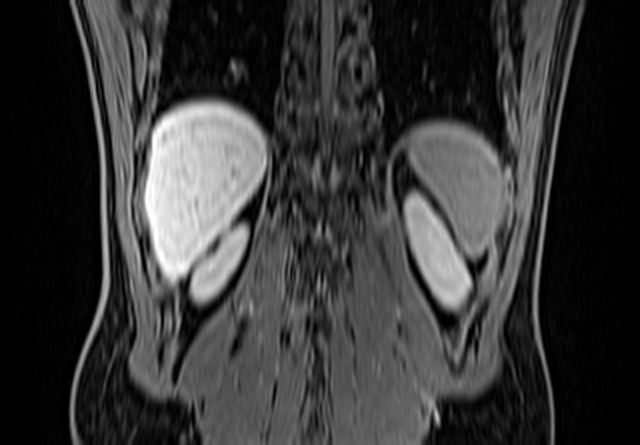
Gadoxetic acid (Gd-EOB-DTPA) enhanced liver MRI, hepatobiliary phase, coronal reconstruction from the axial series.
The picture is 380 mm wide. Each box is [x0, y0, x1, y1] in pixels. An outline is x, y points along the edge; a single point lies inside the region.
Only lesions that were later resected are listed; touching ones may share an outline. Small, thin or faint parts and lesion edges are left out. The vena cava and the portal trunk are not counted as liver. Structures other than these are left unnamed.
The liver occupies outline 201,96 216,96 219,101 240,106 257,122 263,132 267,165 237,216 225,221 221,231 203,244 201,256 182,277 165,282 162,264 152,246 144,200 150,147 164,112 183,101 198,101. The spleen is seen at outline 429,121 432,126 435,121 468,126 463,135 475,137 471,145 483,147 495,168 495,216 485,223 493,231 487,233 480,257 464,251 452,218 410,160 412,147 418,145 414,137.
No resected lesion lies on this slice.